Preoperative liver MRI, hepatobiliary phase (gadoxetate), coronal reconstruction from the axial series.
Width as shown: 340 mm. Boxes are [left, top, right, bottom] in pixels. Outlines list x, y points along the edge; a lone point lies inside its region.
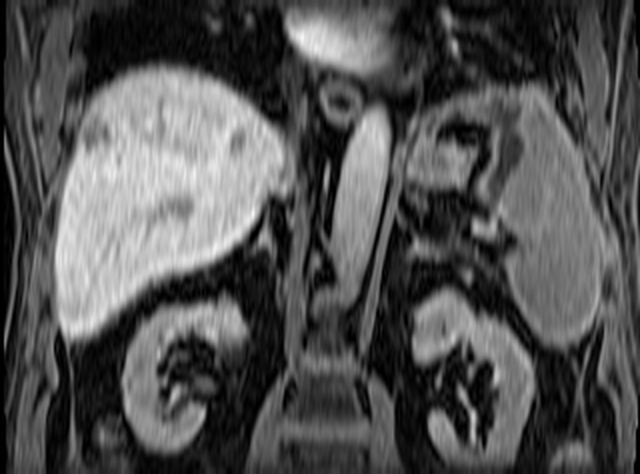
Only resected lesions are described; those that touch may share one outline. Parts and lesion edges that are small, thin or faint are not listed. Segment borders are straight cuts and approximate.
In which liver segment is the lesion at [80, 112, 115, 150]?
Segment VII.
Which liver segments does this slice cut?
Segments VI and VII.
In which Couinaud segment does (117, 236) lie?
Segment VI.
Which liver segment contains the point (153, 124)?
Segment VII.